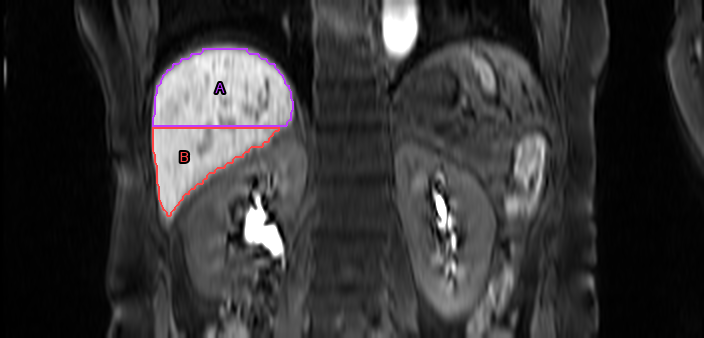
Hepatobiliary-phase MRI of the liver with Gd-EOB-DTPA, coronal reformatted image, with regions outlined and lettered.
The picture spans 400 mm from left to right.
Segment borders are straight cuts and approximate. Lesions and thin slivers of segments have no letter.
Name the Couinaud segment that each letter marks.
A: Couinaud segment VII
B: Couinaud segment VI